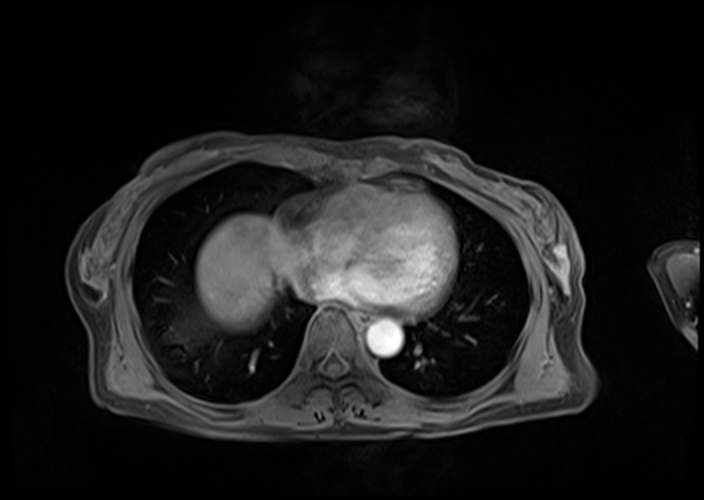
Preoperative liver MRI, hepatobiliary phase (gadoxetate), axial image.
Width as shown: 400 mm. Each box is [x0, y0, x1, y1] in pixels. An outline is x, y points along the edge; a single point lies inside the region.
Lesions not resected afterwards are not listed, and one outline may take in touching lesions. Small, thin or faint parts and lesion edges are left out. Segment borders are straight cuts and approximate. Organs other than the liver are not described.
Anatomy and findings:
- Segment VII (right posterior section, superior): outline 196,278 269,302 271,305 267,313 251,325 222,325 222,322 216,321 204,307
- Segment VIII (right anterior section, superior): outline 236,214 249,214 271,222 295,248 295,271 271,303 194,277 196,260 210,232